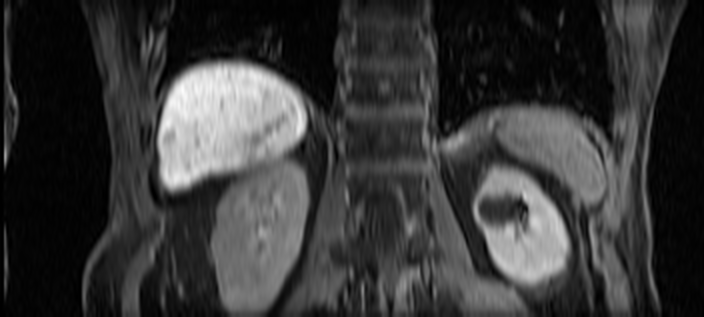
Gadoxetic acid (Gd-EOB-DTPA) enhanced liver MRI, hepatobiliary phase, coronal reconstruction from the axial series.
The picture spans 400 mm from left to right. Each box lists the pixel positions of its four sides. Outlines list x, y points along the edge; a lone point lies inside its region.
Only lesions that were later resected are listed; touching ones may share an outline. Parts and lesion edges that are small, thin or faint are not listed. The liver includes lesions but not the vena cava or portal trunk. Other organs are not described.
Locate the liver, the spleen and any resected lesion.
Liver: outline (199, 63) (254, 63) (257, 69) (276, 74) (299, 96) (305, 125) (293, 146) (281, 157) (273, 157) (270, 163) (247, 163) (244, 168) (231, 168) (228, 173) (205, 173) (202, 179) (195, 179) (184, 189) (169, 189) (162, 178) (158, 146) (164, 107) (176, 80) (189, 69) (196, 69). Spleen: outline (509, 111) (556, 111) (579, 128) (595, 154) (599, 194) (594, 200) (585, 200) (582, 194) (569, 189) (556, 173) (531, 163) (528, 157) (518, 157) (516, 152) (502, 146) (498, 133).
No lesion that was later resected is cut by this slice.